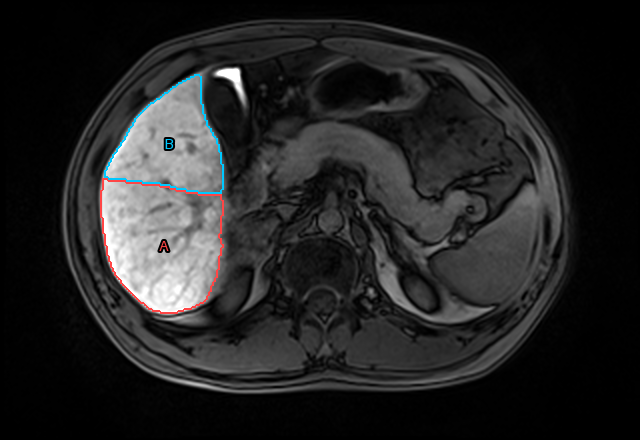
Hepatobiliary-phase MRI of the liver with Gd-EOB-DTPA, axial slice, with lettered outlines.
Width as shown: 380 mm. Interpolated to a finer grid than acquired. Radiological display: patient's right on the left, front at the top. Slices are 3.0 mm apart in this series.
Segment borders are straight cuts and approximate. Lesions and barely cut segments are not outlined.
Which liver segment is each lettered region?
A: S6
B: S5